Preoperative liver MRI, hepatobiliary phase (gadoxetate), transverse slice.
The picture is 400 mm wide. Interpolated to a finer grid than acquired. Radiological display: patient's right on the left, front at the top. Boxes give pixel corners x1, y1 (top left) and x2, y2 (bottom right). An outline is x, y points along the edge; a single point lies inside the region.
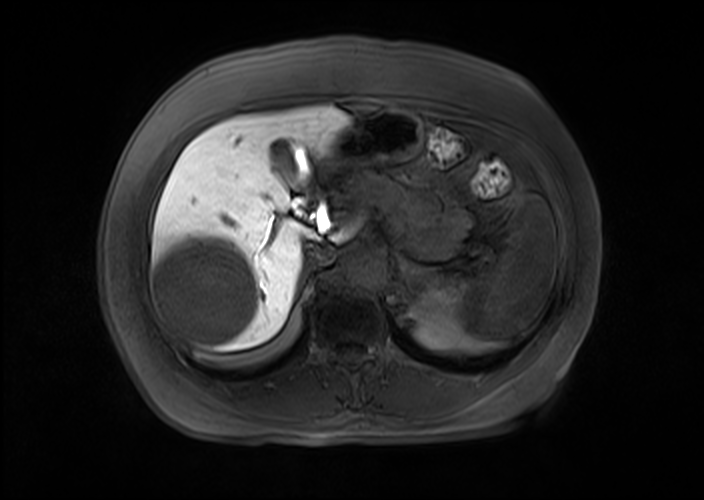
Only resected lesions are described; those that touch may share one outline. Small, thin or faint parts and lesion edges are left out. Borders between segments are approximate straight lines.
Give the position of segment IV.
Outline 314,108 335,108 351,122 349,127 336,131 323,149 312,149 303,141 289,137 272,137 268,143 256,119 256,116 293,114.
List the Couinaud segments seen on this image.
Segments IV, V and VI.
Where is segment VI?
Outline 156,206 299,258 285,321 271,337 239,349 208,349 182,339 158,315 150,283 152,216.
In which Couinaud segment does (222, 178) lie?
Segment V.
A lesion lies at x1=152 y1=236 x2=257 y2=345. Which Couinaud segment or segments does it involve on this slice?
Segment VI.
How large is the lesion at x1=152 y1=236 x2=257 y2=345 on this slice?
About 66 mm.
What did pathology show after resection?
Hepatocellular carcinoma.